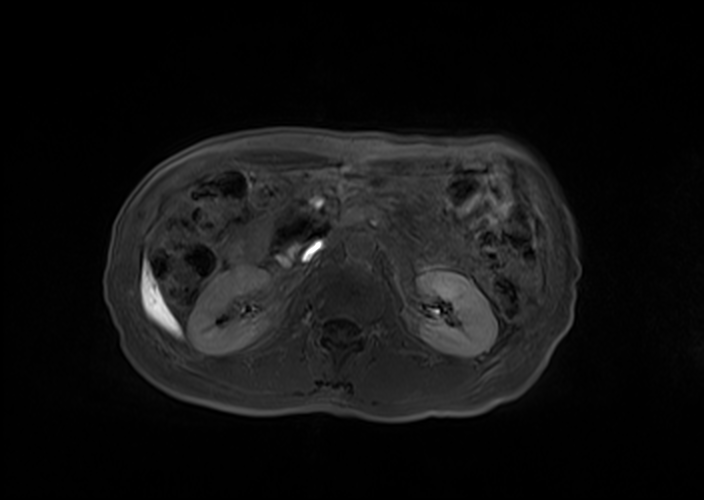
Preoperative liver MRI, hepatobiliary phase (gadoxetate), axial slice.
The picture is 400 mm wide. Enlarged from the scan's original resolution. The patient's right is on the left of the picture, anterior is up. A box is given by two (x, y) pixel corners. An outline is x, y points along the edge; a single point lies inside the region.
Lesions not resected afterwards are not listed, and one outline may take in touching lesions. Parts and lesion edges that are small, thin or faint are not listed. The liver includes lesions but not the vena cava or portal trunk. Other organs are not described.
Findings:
- Liver: outline (142, 262) (147, 262) (147, 269) (153, 276) (157, 291) (163, 296) (171, 315) (179, 322) (179, 331) (168, 331) (146, 311) (142, 297)
- Right paraspinal muscle group: (288, 368)
- Left paraspinal muscle group: (390, 375)